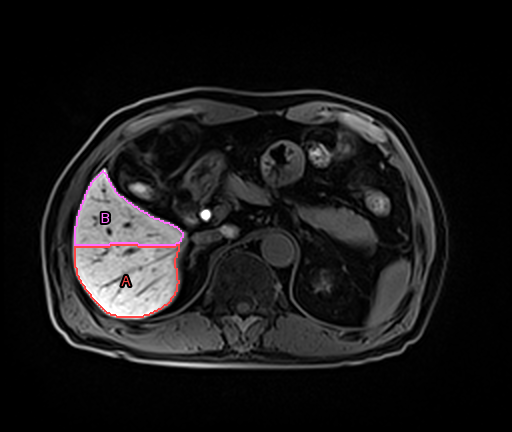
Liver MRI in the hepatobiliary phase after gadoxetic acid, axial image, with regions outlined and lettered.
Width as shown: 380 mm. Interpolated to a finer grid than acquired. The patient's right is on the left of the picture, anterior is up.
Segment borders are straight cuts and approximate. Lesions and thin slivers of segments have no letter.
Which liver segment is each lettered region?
A: Couinaud segment VI
B: Couinaud segment V